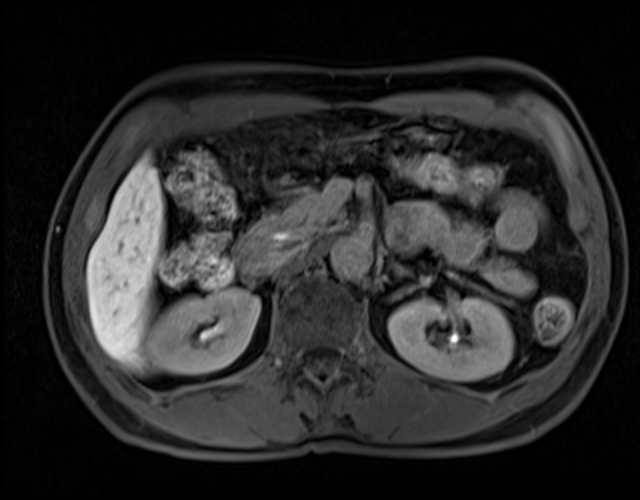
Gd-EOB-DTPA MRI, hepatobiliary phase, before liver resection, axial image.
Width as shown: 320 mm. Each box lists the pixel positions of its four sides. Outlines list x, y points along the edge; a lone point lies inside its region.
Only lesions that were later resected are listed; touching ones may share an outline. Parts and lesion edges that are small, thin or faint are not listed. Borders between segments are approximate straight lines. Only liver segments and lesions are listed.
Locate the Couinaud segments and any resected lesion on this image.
Segment 5: outline (146, 152) (151, 154) (151, 165) (165, 194) (163, 239) (153, 277) (88, 279) (88, 254) (110, 213) (110, 200) (124, 176). Segment 6: outline (88, 280) (151, 280) (151, 311) (143, 330) (143, 369) (114, 359) (96, 339) (88, 309).
No resected lesion lies on this slice.